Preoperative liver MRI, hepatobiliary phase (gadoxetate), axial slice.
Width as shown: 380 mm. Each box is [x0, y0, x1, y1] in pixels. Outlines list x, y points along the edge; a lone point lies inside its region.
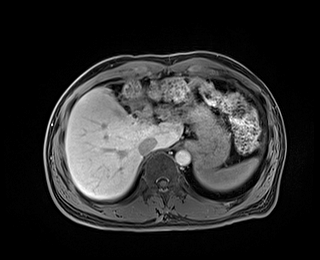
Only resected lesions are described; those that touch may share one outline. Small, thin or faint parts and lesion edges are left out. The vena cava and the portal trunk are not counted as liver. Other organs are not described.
The liver lies at outline 101,86 109,88 123,110 144,126 157,125 170,119 179,120 183,126 181,137 166,148 156,150 157,140 153,136 145,137 139,142 138,150 141,157 135,169 134,179 123,194 111,199 96,199 79,189 69,170 65,150 65,131 74,104 80,96. The spleen occupies outline 254,158 258,159 258,164 255,169 239,184 231,188 212,187 207,185 196,174 197,172 229,169 235,165 241,164.
No lesion that was later resected is cut by this slice.